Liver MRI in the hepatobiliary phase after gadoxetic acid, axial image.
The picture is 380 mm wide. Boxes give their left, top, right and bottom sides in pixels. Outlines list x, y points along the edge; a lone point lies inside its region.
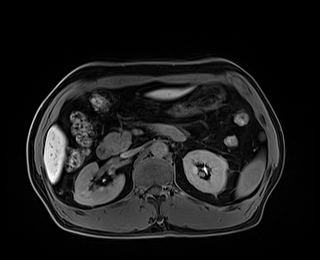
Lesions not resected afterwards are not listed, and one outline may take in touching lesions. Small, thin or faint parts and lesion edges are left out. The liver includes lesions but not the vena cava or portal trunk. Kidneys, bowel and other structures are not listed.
The liver occupies left=43, top=125, right=66, bottom=184 and left=144, top=87, right=193, bottom=99. The spleen occupies left=237, top=157, right=263, bottom=194. The right paraspinal musculature lies at left=76, top=199, right=153, bottom=230. Left paraspinal musculature: left=159, top=196, right=250, bottom=227.
No resected lesion lies on this slice.